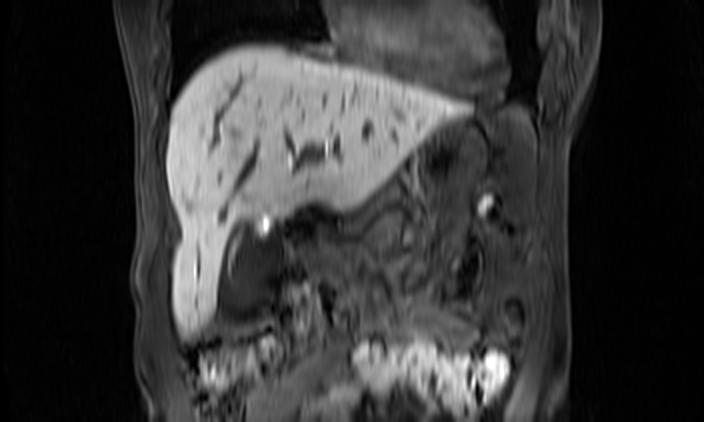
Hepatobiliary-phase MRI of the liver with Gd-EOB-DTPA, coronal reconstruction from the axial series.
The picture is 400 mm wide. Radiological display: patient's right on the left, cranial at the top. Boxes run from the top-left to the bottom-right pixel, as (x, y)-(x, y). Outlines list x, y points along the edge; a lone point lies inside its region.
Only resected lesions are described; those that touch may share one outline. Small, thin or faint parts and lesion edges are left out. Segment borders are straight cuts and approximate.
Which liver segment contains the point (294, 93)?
Segment IV (left medial section).
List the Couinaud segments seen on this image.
Segments II, III, IV, V and VIII.
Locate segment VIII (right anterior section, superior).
Outline (243, 42) (275, 43) (275, 46) (257, 48) (257, 72) (251, 75) (257, 138) (253, 184) (167, 184) (166, 143) (172, 106) (196, 69) (215, 53) (220, 53) (223, 47) (241, 47).